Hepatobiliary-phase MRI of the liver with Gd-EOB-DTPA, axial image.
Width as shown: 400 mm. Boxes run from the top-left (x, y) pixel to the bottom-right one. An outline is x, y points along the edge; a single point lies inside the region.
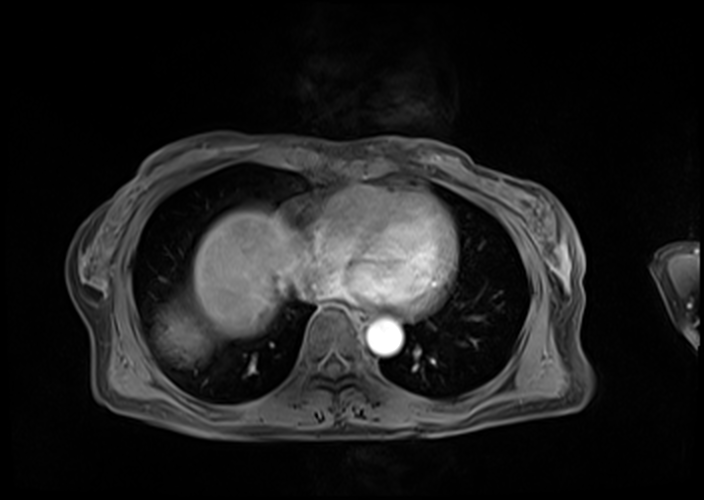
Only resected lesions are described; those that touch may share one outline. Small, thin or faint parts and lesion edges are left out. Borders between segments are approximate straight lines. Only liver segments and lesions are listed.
Segment VII: outline 194,278 277,304 279,311 263,331 241,339 226,331 219,349 211,357 197,363 180,361 164,349 158,324 172,302 194,295. Segment VIII lies at outline 242,208 273,214 297,242 299,261 295,271 279,284 283,298 279,305 194,277 194,256 198,246 226,214. The focal liver lesion lies at outline 242,208 261,210 279,220 289,271 279,284 283,299 275,319 263,331 238,339 227,329 214,325 200,309 192,291 192,280 198,246 226,214, lying in segment VIII with extension into segment VII, 75 mm across on this slice.